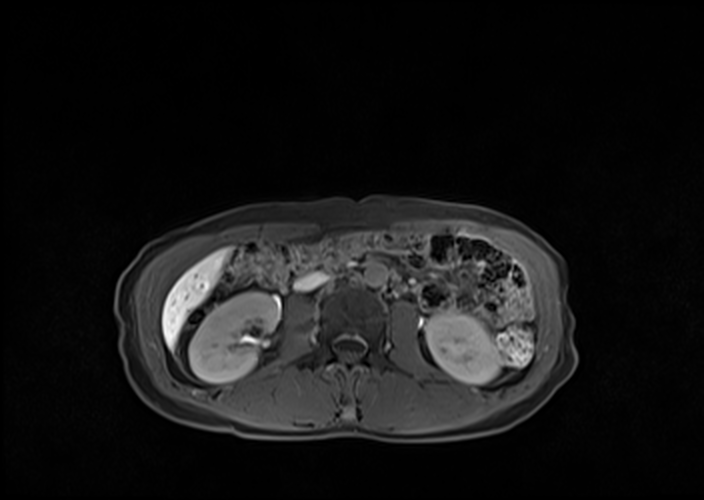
Liver MRI in the hepatobiliary phase after gadoxetic acid, axial slice.
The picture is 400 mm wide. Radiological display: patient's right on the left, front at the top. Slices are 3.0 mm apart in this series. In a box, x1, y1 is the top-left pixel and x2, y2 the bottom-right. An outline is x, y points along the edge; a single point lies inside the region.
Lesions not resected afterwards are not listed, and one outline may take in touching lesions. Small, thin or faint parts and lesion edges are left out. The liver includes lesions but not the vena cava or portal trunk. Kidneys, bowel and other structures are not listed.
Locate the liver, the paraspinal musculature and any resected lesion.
The liver lies at outline 224,246 233,246 233,255 209,293 189,312 177,334 175,349 168,349 162,331 166,296 192,264. Right paraspinal musculature: outline 304,370 310,378 325,376 335,382 335,413 329,421 268,425 230,415 218,407 216,400 220,394 244,382 279,378 288,372. The left paraspinal musculature lies at outline 384,376 409,380 422,388 428,384 463,386 483,398 483,409 453,425 444,423 443,427 421,431 370,427 362,421 356,384 360,380 381,382.
This slice passes through no resected lesion.